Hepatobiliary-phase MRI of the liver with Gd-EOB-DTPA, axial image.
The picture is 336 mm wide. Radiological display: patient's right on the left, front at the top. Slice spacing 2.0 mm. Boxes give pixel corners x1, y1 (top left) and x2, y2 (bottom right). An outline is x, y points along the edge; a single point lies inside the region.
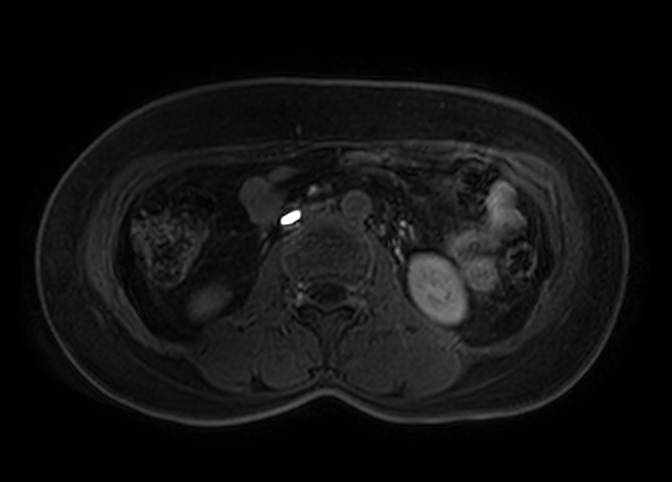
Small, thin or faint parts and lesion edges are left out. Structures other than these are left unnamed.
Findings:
- Right back muscle group (paraspinal): outline 288,318 313,332 323,352 321,363 309,366 309,381 266,387 252,373 249,387 230,391 202,375 200,358 220,334 230,330 236,334 245,332 265,322 285,338
- Left back muscle group (paraspinal): outline 352,330 365,330 370,344 395,334 406,346 412,345 410,336 416,330 423,330 459,356 461,371 439,391 406,393 403,381 389,393 368,391 344,375 344,354 338,344